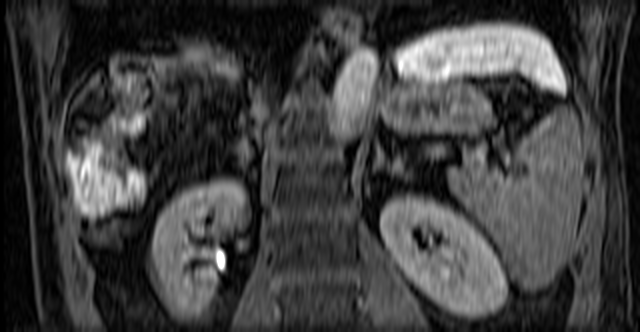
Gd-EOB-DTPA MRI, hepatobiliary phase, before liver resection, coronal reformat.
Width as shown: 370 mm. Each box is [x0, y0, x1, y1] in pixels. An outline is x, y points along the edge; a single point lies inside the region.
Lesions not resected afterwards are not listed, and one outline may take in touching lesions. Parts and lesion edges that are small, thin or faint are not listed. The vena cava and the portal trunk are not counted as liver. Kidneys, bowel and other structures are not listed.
Liver: [398, 21, 563, 87]. The spleen occupies outline 559,109 575,115 573,128 579,131 581,185 575,232 571,247 551,278 541,289 526,289 494,234 462,200 456,172 486,171 488,176 502,176 505,182 527,176 524,146.